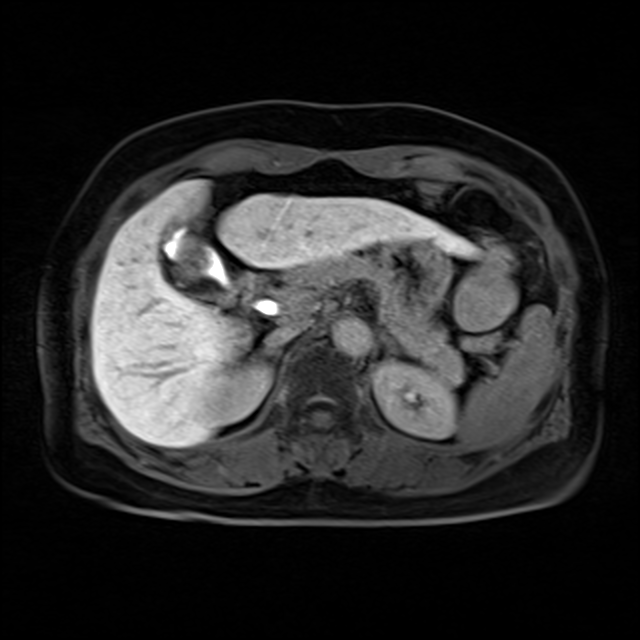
Hepatobiliary-phase MRI of the liver with Gd-EOB-DTPA, axial slice.
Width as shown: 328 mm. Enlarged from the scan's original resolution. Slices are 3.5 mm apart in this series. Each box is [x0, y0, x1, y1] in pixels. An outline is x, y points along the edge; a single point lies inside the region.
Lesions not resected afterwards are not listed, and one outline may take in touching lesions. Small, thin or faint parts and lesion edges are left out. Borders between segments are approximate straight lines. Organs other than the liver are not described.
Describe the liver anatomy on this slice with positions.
Segment III (left lateral section, inferior) occupies outline 264,192 383,198 413,208 443,222 450,230 469,236 487,254 487,259 476,261 448,255 423,241 382,241 330,255 309,265 254,267 244,263 218,239 216,218 232,204. Segment IV (left medial section) lies at outline 192,178 211,182 211,201 191,219 172,219 163,226 161,237 156,239 132,217 148,200 167,192 174,184. Segment V (right anterior section, inferior) is seen at outline 132,218 159,240 157,263 165,279 196,304 243,320 247,326 245,335 92,355 94,304 108,244 114,232. Segment VI (right posterior section, inferior) lies at outline 242,336 251,338 251,347 237,361 218,369 207,380 197,400 197,419 209,430 209,435 199,443 150,443 128,431 98,393 92,373 92,356 96,354 221,342.
No lesion that was later resected is cut by this slice.